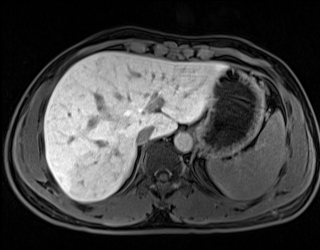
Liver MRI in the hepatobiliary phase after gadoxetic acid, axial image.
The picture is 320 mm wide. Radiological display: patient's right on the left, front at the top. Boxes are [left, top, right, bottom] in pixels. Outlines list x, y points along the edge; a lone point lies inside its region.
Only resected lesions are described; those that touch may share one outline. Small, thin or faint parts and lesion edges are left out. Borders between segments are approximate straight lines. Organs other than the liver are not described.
Segment I is seen at (162, 125). Segment II: (188, 87). Segment IV lies at (140, 80). Segment VII is seen at (87, 171). Segment VIII is seen at (85, 106).